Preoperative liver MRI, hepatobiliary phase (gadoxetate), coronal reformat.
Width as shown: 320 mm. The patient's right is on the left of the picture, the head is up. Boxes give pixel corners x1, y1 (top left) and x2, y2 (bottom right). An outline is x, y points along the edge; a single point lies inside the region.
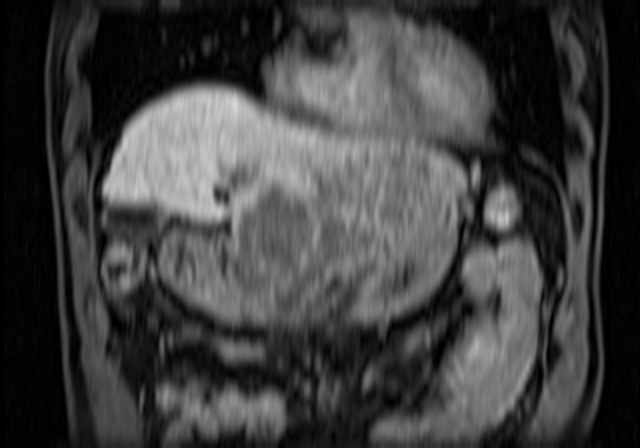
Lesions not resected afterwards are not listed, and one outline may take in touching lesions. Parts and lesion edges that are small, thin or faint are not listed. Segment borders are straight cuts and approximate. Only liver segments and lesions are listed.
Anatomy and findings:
- Segment II: (297, 153)
- Segment III: (288, 238)
- Segment IV: (176, 152)
- Hepatic lesion: x1=212 y1=133 x2=467 y2=321; in segment III with extension into segment II; longest diameter 130 mm here; hypointense to the surrounding liver